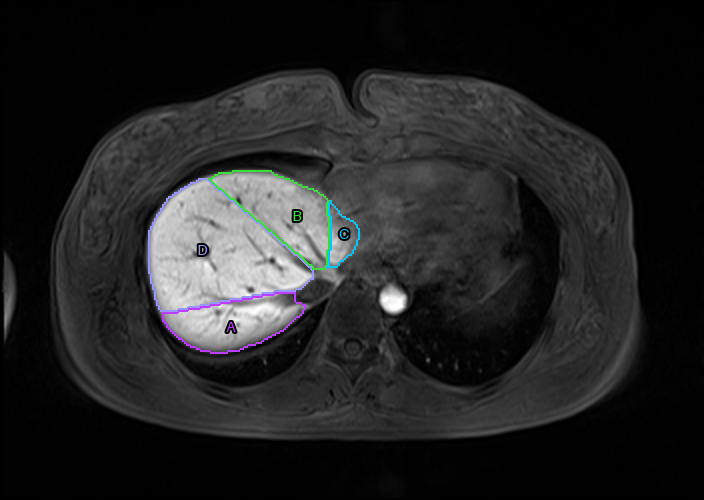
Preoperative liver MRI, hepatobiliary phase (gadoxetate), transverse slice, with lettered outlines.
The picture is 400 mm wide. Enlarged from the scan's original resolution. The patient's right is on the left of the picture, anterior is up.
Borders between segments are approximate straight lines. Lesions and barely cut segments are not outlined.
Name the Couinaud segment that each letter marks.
A: S7
B: S4
C: S2
D: S8